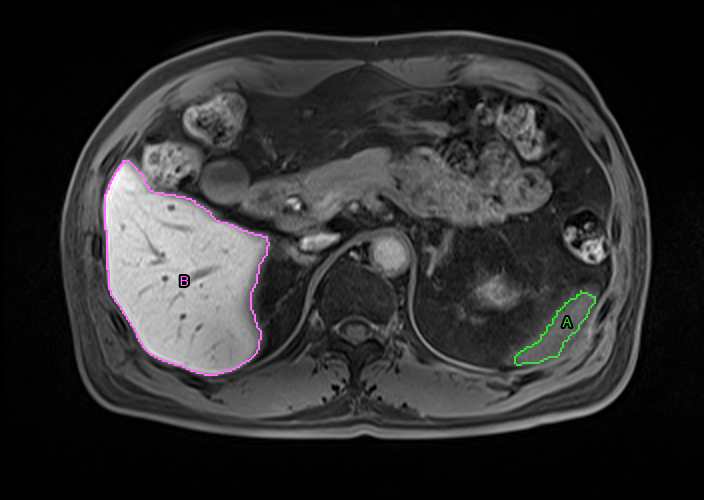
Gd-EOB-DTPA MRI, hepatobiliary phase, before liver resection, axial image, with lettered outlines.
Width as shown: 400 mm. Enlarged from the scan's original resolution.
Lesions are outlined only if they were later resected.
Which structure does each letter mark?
A: spleen
B: liver